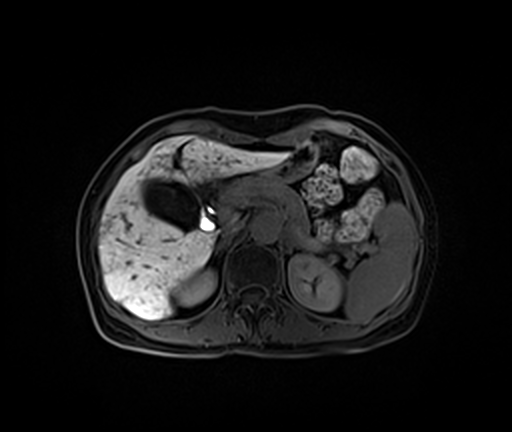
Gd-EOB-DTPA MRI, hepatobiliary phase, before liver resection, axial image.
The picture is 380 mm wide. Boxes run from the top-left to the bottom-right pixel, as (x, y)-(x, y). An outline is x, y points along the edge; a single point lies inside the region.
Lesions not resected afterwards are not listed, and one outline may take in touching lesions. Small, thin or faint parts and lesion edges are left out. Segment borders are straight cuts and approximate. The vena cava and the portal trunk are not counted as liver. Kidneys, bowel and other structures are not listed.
Liver: outline (180, 136) (248, 152) (283, 152) (287, 157) (251, 171) (192, 177) (184, 165) (184, 146) (190, 143) (186, 139) (169, 154) (167, 175) (141, 180) (139, 193) (150, 216) (184, 234) (203, 232) (211, 238) (207, 261) (167, 294) (169, 313) (146, 319) (114, 299) (106, 287) (100, 224) (120, 178) (154, 146). Spleen: outline (394, 204) (403, 206) (411, 230) (411, 247) (405, 275) (393, 299) (387, 305) (374, 311) (365, 321) (354, 321) (344, 309) (346, 284) (350, 276) (353, 276) (368, 258) (380, 251) (378, 226) (386, 210).